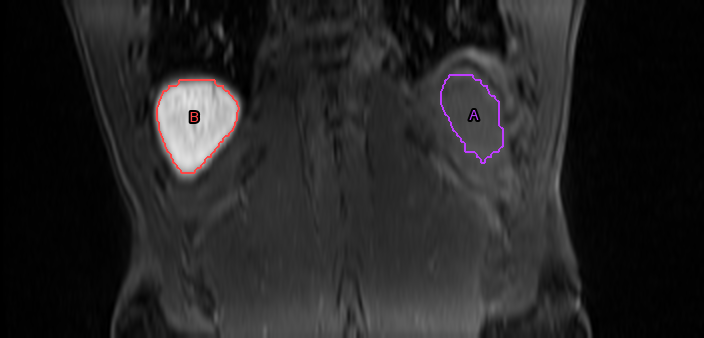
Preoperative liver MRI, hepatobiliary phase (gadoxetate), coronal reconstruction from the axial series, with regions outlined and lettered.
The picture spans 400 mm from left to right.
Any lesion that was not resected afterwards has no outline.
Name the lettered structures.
A: spleen
B: liver